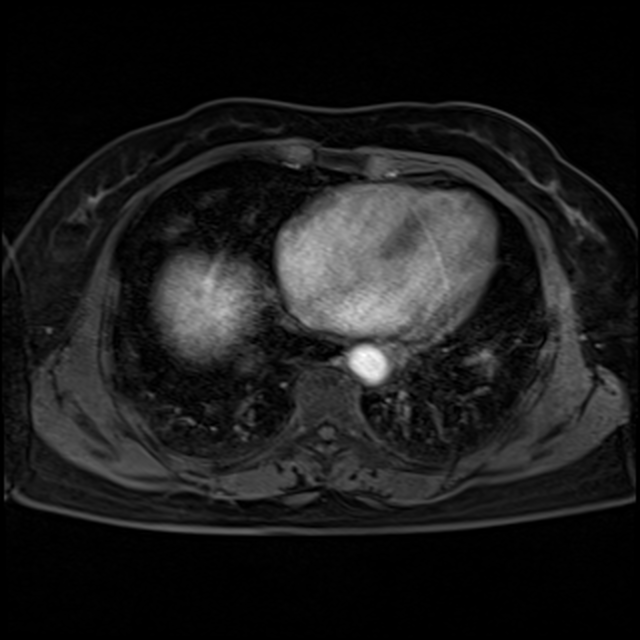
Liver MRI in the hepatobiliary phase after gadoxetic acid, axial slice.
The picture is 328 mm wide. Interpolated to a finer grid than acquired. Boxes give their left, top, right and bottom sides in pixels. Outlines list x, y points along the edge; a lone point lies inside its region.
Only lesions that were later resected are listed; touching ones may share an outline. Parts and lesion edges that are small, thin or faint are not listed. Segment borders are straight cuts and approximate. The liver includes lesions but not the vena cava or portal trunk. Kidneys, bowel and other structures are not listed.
{"liver": "left=154, top=254, right=255, bottom=353"}
No lesion that was later resected is cut by this slice.